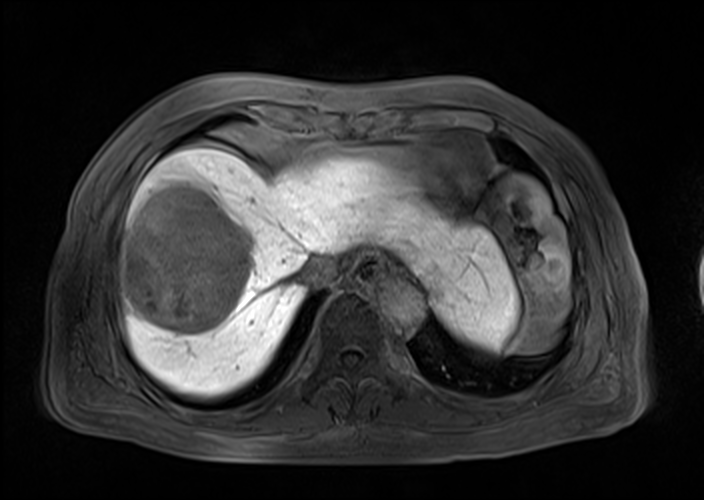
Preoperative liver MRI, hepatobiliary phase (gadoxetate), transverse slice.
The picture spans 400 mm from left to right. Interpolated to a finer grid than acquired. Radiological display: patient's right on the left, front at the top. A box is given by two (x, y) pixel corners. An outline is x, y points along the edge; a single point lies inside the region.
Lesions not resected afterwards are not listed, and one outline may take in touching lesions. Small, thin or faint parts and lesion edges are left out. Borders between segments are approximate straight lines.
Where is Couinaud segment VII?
Outline (282, 282) (307, 286) (307, 291) (303, 292) (267, 363) (253, 377) (229, 391) (213, 395) (180, 391) (154, 375) (134, 353) (130, 322).
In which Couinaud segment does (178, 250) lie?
Couinaud segment VIII.
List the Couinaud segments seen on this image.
Couinaud segments II, IV, VII and VIII.
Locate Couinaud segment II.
Outline (390, 168) (405, 176) (442, 220) (454, 228) (481, 226) (497, 244) (519, 302) (515, 325) (497, 347) (478, 351) (454, 335) (432, 305) (432, 286) (395, 247) (368, 239) (336, 251).
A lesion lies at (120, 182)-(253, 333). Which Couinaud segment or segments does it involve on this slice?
Couinaud segment VIII, partly also Couinaud segment VII.
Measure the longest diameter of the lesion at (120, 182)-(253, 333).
About 88 mm.
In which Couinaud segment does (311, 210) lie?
Couinaud segment IV.
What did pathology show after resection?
Hepatocellular carcinoma.